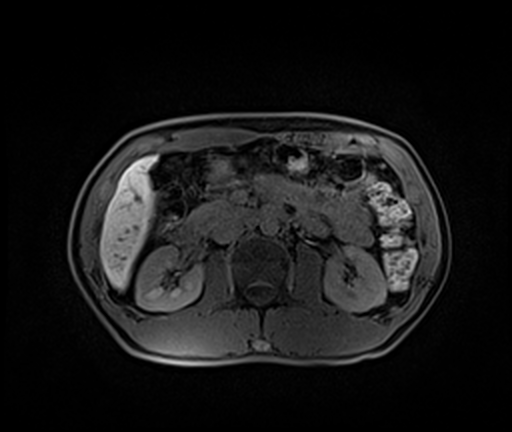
Gadoxetic acid (Gd-EOB-DTPA) enhanced liver MRI, hepatobiliary phase, axial image.
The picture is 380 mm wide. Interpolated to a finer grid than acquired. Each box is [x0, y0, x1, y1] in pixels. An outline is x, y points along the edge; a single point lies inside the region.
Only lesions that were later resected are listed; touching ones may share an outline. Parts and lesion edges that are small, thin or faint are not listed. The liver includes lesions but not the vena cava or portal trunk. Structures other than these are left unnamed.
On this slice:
- Liver: outline 142,158 153,158 153,163 147,170 147,181 151,190 151,213 143,232 143,241 131,262 127,283 123,287 116,287 110,281 100,255 104,220 108,206 118,189 120,178 134,162
- Right paraspinal musculature: outline 222,312 253,312 257,316 257,333 245,344 243,353 198,355 168,351 152,345 140,335 136,327 140,320 154,316
- Left paraspinal musculature: outline 272,310 301,310 306,314 313,312 328,318 345,318 350,322 371,322 383,328 383,337 369,347 337,353 278,351 264,335 264,326